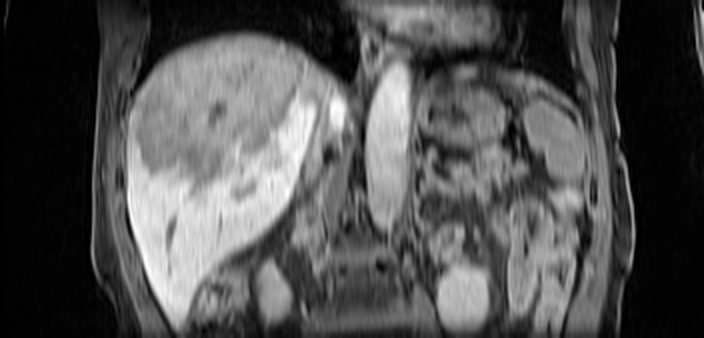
Hepatobiliary-phase MRI of the liver with Gd-EOB-DTPA, coronal reformatted image.
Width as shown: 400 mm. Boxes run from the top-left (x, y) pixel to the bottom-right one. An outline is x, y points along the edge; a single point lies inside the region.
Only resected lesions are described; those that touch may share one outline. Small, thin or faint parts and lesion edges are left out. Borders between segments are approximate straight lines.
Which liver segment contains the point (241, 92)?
Segment VIII.
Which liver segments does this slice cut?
Segments V and VIII.
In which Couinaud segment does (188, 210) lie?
Segment V.
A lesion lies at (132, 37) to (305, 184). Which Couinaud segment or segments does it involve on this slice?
Segment VIII with extension into segment V.
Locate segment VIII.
Outline 219,32 266,32 269,37 282,37 285,48 297,48 305,59 313,80 313,120 302,153 132,152 134,112 148,75 174,48 184,48 199,37 216,37.
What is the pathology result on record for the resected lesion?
Hepatocellular carcinoma.